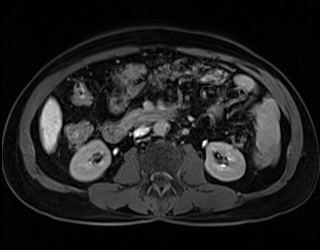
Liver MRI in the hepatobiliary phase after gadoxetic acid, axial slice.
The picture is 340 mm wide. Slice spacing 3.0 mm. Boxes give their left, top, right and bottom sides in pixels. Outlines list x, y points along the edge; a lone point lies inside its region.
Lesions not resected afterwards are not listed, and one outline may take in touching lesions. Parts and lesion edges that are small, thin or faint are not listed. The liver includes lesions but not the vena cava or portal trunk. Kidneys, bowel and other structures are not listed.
The liver lies at left=41, top=99, right=60, bottom=150. The right back muscle group (paraspinal) is seen at left=89, top=188, right=156, bottom=213. The left back muscle group (paraspinal) occupies left=163, top=190, right=235, bottom=214.